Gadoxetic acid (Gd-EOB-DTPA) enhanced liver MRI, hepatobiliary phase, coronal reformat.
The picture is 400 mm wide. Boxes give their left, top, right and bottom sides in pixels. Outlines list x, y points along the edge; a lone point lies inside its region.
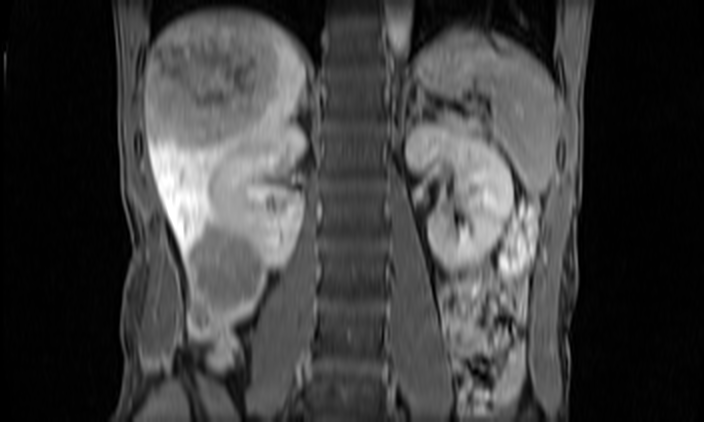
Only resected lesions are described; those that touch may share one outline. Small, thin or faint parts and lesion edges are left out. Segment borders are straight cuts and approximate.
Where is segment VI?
Outline (146, 127) (273, 133) (231, 152) (207, 186) (227, 235) (248, 237) (269, 265) (253, 315) (234, 326) (192, 315) (208, 307) (188, 299) (190, 275) (152, 177).
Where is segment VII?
Outline (191, 16) (256, 16) (269, 26) (280, 26) (281, 35) (291, 38) (299, 61) (305, 64) (305, 72) (303, 88) (297, 91) (299, 98) (286, 126) (146, 126) (144, 85) (150, 48) (167, 26) (178, 26).
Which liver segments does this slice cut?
Segments VI and VII.
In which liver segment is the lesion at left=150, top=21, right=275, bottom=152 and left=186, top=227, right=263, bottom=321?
Segment VII with extension into segment VI.
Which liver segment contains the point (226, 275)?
Segment VI.